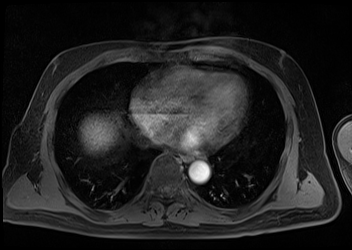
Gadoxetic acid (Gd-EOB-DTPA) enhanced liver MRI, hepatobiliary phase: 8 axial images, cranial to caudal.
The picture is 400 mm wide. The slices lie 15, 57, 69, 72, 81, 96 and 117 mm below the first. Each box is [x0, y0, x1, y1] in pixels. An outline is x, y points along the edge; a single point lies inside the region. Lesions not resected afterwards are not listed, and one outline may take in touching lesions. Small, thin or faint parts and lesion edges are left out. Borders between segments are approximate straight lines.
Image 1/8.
Cuts segment VIII.
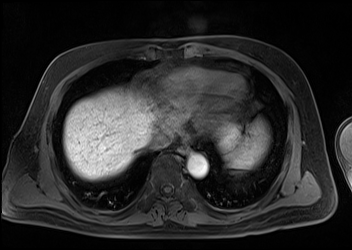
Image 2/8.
Cuts segments II, IV, VII and VIII.
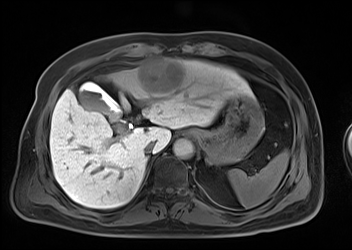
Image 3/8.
Cuts segments I, III, IV, V and VI. Liver lesion at [137, 60, 183, 93], lying in segment III, measuring 54 mm on this slice, darker than the surrounding parenchyma.
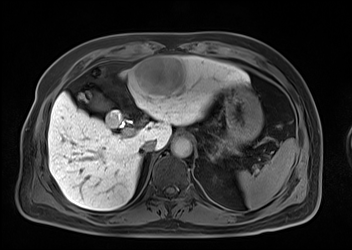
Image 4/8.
Cuts segments I, III, V and VI. Liver lesion at [134, 57, 182, 94], located in segment III, measuring 57 mm on this slice, hypointense relative to the liver.
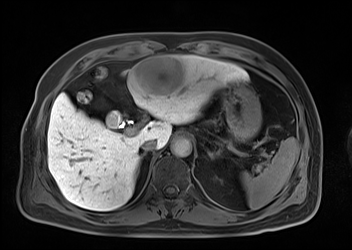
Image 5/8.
Cuts segments I, III, V and VI. Liver lesion at [134, 57, 183, 94], located in segment III, longest diameter 58 mm here, darker than the surrounding parenchyma.
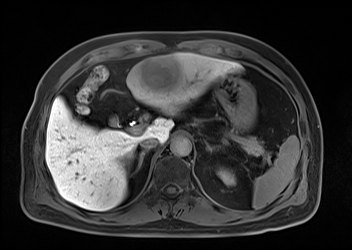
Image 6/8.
Cuts segments I, III, V and VI. Liver lesion at [135, 57, 180, 91], lying in segment III, 52 mm across on this slice, hypointense relative to the liver.
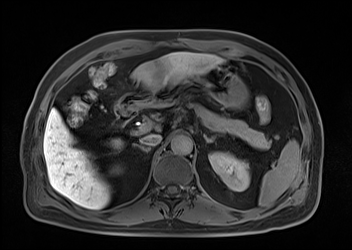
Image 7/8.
Cuts segments III, V and VI. Liver lesion at [154, 63, 163, 80], located in segment III, 20 mm across on this slice, darker than the surrounding parenchyma.
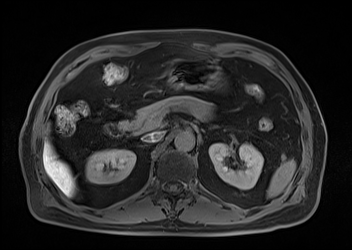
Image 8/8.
Cuts the liver.
Impression: liver lesion in segment III with extension into segment II, up to 58 mm across; later resected. Pathology after resection: hepatocellular carcinoma.